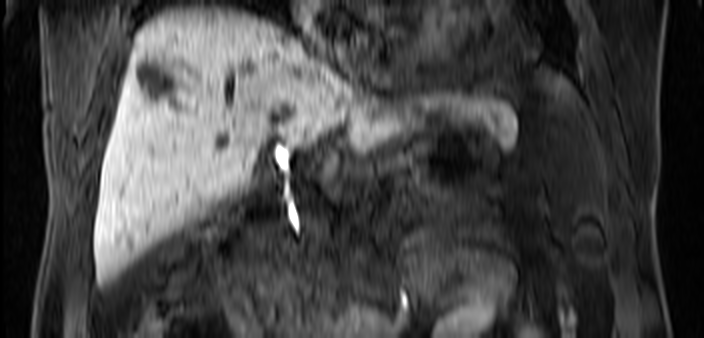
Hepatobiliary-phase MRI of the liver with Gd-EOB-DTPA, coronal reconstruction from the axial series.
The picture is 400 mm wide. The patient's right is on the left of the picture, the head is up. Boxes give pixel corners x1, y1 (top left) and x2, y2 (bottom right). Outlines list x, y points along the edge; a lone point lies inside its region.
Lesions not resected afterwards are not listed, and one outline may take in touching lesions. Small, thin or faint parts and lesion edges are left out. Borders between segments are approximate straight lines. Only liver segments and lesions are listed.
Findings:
- Segment I (caudate lobe): outline 331,153 338,153 339,154 339,167 335,170 332,179 325,179 324,175 320,172 320,170 324,167 324,159 329,158
- Segment II (left lateral section, superior): outline 337,84 355,85 359,91 353,96 355,100 426,100 429,95 482,95 485,100 504,100 507,106 513,107 517,130 487,131 478,120 413,120 402,131 332,131 322,101
- Segment III (left lateral section, inferior): outline 348,132 395,132 395,135 391,136 388,142 384,142 382,147 369,152 367,157 354,157 and outline 492,132 515,132 517,141 513,151 503,152 498,146 496,138 492,135
- Segment IV (left medial section): outline 271,37 290,37 307,58 314,58 343,80 321,101 331,128 324,142 285,147 278,141 274,117 282,114 284,101 292,96 272,83 284,70 280,59 268,51
- Segment V (right anterior section, inferior): outline 105,153 258,153 259,157 253,159 247,183 235,194 179,226 132,268 125,268 120,279 100,289 94,223
- Segment VIII (right anterior section, superior): outline 201,5 252,16 279,33 269,38 267,51 279,59 283,70 271,83 291,96 283,101 281,114 273,117 277,141 283,146 263,147 260,153 106,152 136,38 159,16 198,11
- Focal liver lesion: x1=132 y1=58 x2=177 y2=99; in segment VIII; longest diameter 29 mm here; hypointense relative to the liver